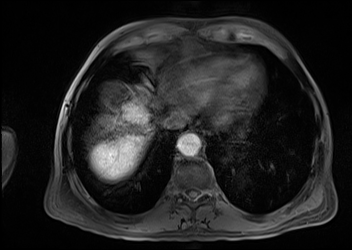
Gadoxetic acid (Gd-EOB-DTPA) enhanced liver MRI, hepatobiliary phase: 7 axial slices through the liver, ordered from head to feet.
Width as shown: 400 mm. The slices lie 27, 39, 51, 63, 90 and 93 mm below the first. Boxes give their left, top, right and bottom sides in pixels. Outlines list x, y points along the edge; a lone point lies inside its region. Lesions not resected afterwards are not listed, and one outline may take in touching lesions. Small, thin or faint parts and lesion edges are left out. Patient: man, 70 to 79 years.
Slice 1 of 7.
Shows the liver.
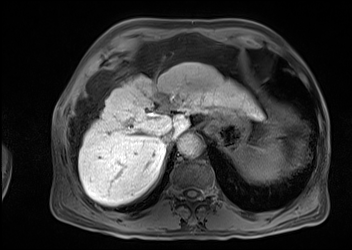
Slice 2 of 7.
Shows the liver.
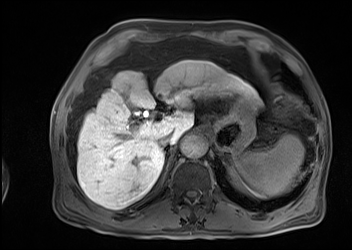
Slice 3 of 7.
Shows the liver.
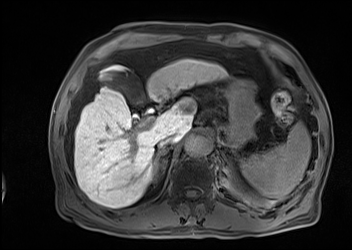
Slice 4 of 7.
Shows the liver. Liver lesion at left=177, top=97, right=197, bottom=115, longest diameter 25 mm here, hypointense to the surrounding liver.
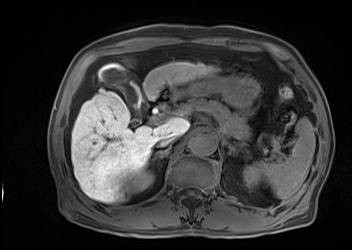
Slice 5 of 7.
Shows the liver.
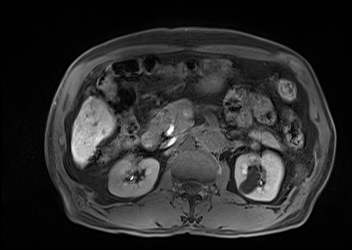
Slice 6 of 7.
Shows the liver.
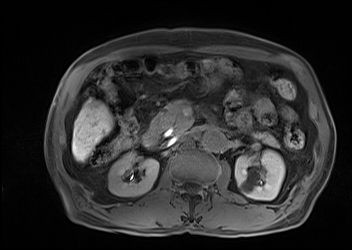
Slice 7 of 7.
Shows the liver.
Impression: liver lesion, up to 25 mm across; later resected. Histology of the resected specimen: hepatocellular carcinoma.